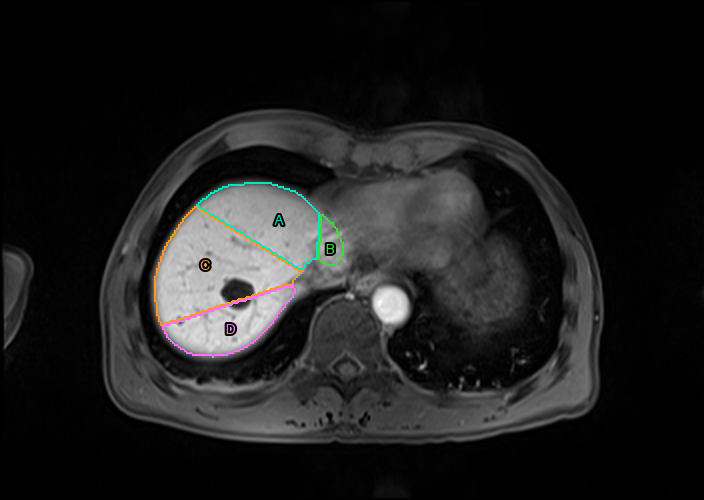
Gadoxetic acid (Gd-EOB-DTPA) enhanced liver MRI, hepatobiliary phase, transverse slice, with regions outlined and lettered.
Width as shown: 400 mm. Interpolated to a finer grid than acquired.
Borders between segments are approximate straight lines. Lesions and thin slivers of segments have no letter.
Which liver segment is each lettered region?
A: segment IV
B: segment II
C: segment VIII
D: segment VII